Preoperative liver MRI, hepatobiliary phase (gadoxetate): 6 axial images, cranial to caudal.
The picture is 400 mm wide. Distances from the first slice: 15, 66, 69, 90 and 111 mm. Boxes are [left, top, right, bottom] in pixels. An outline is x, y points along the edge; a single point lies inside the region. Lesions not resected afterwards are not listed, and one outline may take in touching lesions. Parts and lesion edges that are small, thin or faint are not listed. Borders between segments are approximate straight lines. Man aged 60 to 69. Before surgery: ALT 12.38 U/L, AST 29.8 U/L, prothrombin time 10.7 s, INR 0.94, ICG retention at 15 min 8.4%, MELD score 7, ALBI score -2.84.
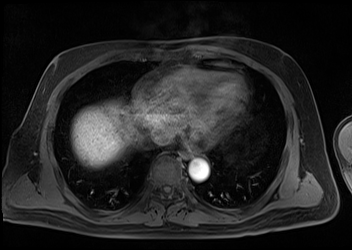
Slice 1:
Seen here: segments 7 and 8.
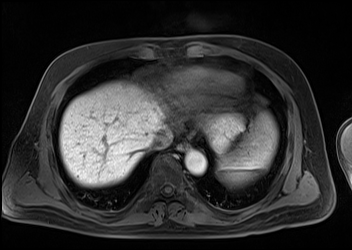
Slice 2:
Seen here: segments 2, 4, 7 and 8.
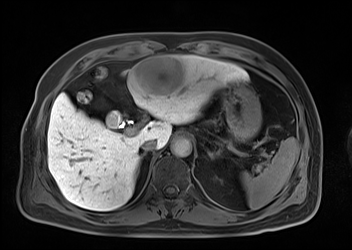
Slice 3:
Seen here: segments 1, 3, 5 and 6. Hepatic lesion at [134, 57, 183, 94], lying in segment 3, longest diameter 58 mm here, hypointense relative to the liver.
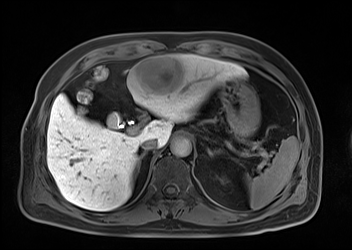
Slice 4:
Seen here: segments 1, 3, 5 and 6. Hepatic lesion at [135, 57, 183, 93], in segment 3, longest diameter 56 mm here, darker than the surrounding parenchyma.
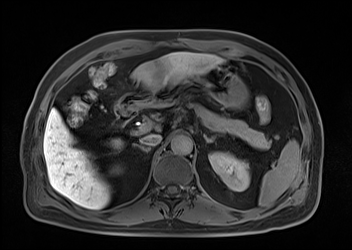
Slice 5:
Seen here: segments 3, 5 and 6. Hepatic lesion at [154, 63, 163, 80], located in segment 3, longest diameter 20 mm here, darker than the surrounding parenchyma.
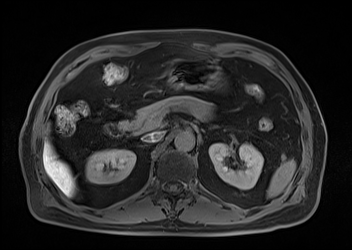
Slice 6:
Seen here: the liver.
Summary: hepatic lesion in segment 3, extending into segment 2, up to 58 mm across; later resected. Histology of the resected specimen: hepatocellular carcinoma.
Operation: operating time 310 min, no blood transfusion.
Outcome: no grade B/C post-hepatectomy liver failure.